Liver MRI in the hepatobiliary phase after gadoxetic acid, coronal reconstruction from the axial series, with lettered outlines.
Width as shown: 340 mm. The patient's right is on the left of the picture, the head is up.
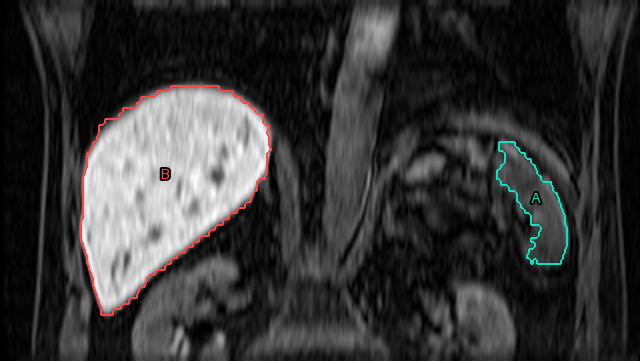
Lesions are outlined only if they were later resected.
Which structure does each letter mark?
A: spleen
B: liver